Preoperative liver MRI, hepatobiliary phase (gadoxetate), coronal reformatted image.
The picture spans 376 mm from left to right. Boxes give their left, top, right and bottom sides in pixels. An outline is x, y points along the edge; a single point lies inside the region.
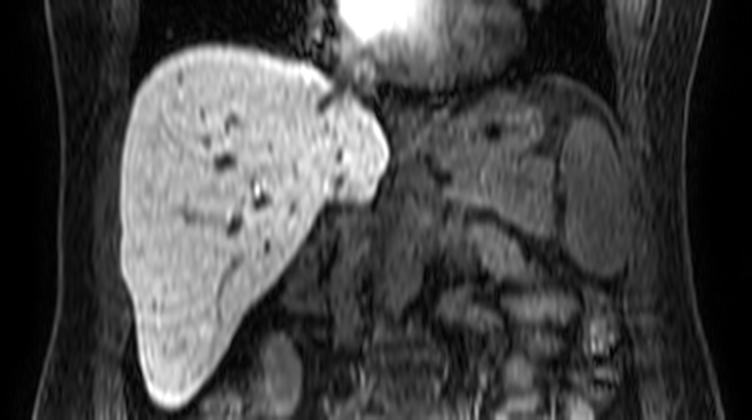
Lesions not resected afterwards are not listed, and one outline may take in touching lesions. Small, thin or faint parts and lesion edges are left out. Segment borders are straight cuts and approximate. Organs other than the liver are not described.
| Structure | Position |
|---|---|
| segment 1 | outline (349, 96) (360, 100) (373, 113) (387, 145) (385, 170) (368, 199) (345, 199) (336, 191) (328, 195) (320, 171) (324, 144) (338, 109) |
| segment 4 | outline (325, 84) (327, 85) (327, 102) (329, 104) (332, 104) (335, 100) (343, 100) (343, 102) (335, 113) (335, 118) (324, 143) (326, 134) (324, 125) (326, 117) (322, 114) (322, 101) (326, 90) |
| segment 5 | outline (123, 172) (320, 172) (327, 193) (287, 262) (241, 313) (219, 358) (184, 403) (159, 403) (148, 390) (138, 346) (134, 297) (122, 270) |
| segment 8 | outline (195, 44) (252, 48) (293, 64) (304, 64) (325, 81) (321, 101) (325, 134) (319, 171) (124, 171) (126, 133) (144, 81) (169, 56) |
No lesion that was later resected is cut by this slice.